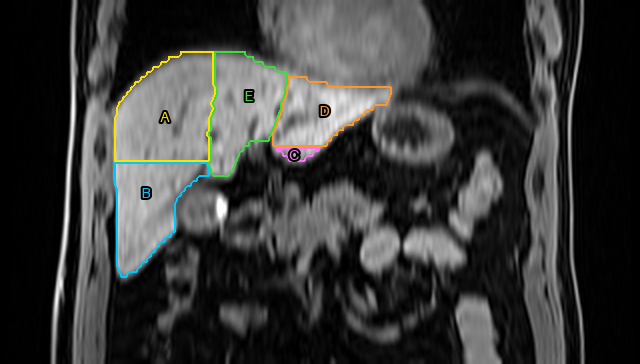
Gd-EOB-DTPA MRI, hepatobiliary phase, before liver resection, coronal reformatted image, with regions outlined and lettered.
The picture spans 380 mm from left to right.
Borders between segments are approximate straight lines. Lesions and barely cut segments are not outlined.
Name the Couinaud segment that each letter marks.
A: segment 8
B: segment 5
C: segment 3
D: segment 2
E: segment 4